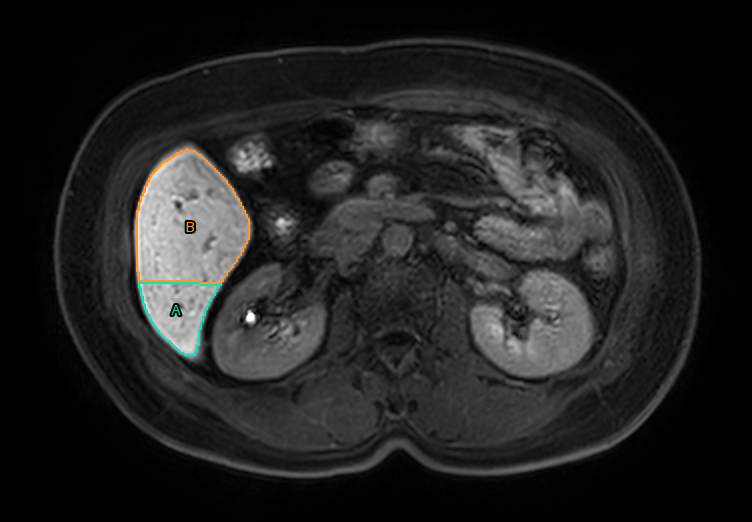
Hepatobiliary-phase MRI of the liver with Gd-EOB-DTPA, axial image, with lettered outlines.
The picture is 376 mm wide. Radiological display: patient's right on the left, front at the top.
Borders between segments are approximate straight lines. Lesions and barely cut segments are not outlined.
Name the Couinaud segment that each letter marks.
A: segment VI (right posterior section, inferior)
B: segment V (right anterior section, inferior)